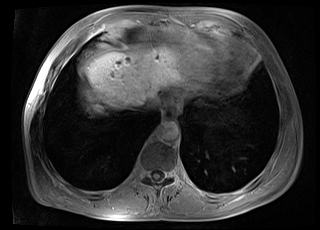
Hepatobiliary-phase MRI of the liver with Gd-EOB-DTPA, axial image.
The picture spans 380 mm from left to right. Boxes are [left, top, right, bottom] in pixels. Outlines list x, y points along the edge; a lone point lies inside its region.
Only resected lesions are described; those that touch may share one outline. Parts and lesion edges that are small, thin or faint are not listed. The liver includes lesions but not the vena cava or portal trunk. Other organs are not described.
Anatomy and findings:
- Liver: [85, 48, 185, 118]
- Hepatic lesion: [85, 103, 111, 118]; longest diameter 32 mm here